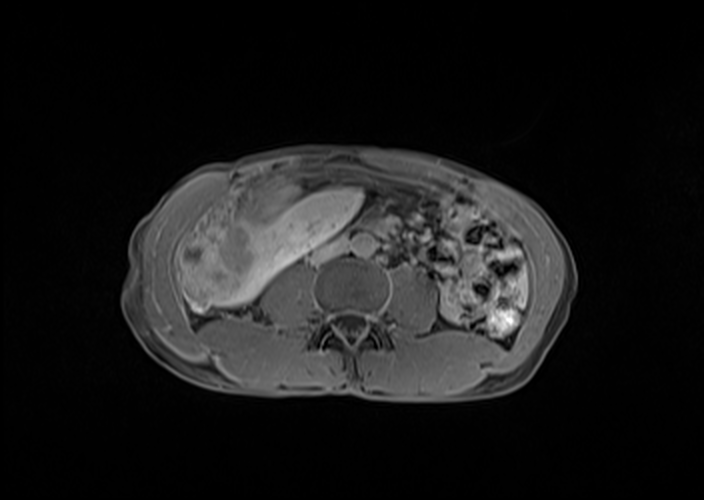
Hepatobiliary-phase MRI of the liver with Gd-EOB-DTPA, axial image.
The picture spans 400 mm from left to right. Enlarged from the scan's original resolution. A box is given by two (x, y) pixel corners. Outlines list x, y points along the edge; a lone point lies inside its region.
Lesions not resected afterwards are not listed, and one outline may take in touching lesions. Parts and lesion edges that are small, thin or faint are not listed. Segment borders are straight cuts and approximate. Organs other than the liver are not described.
Segment IV lies at outline (330, 188) (361, 188) (363, 199) (353, 219) (341, 231) (322, 241) (296, 209) (296, 204). Segment V occupies outline (260, 196) (275, 196) (275, 211) (261, 224) (260, 230) (273, 226) (286, 210) (295, 206) (315, 235) (321, 238) (319, 247) (286, 267) (230, 229) (226, 218) (243, 216) (256, 205). Segment VI is seen at outline (220, 220) (225, 220) (230, 230) (285, 267) (245, 305) (212, 305) (209, 309) (198, 309) (184, 293) (184, 270) (176, 250) (206, 222). The liver lesion occupies (182, 196)-(275, 309), lying in segment VI, extending into segment V, measuring 78 mm on this slice.